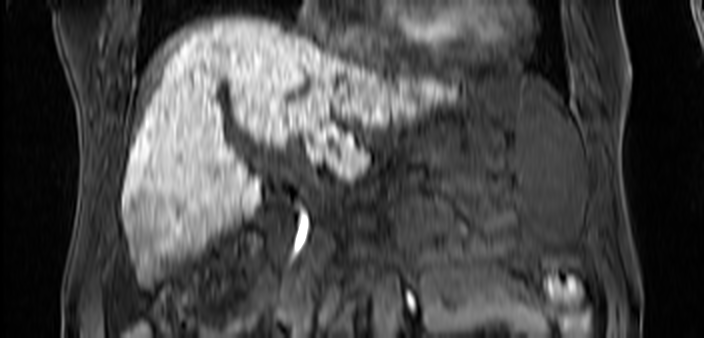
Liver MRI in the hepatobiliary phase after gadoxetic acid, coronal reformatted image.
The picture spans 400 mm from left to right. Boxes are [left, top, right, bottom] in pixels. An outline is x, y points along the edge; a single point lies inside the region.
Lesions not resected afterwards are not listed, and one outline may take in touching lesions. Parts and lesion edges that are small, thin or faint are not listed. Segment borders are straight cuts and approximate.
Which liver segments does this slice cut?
Segments 1, 2, 4, 5 and 8.
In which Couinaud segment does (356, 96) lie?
Segment 2.
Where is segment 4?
Outline 284,27 295,37 310,37 311,46 319,48 329,64 325,85 329,115 302,131 288,109 302,75 286,51 284,38 278,35.
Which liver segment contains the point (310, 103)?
Segment 4.